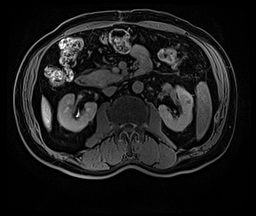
Liver MRI in the hepatobiliary phase after gadoxetic acid, axial image.
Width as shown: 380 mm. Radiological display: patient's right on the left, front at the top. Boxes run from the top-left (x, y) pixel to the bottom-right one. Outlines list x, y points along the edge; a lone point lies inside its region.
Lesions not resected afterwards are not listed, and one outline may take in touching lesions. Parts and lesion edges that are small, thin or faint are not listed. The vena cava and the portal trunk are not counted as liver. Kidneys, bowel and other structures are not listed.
Liver: outline 43,97 46,100 46,101 49,106 49,109 50,110 50,125 49,126 49,128 48,128 45,125 44,121 43,120 42,107 41,106 42,98. The spleen lies at outline 200,83 203,83 205,85 209,96 209,122 205,134 200,139 198,139 196,137 198,109 197,87. The right paraspinal muscle group occupies outline 108,137 115,142 118,140 122,140 126,144 126,151 121,157 120,161 118,163 109,165 107,168 88,168 81,164 80,156 84,152 95,148. The left paraspinal muscle group is seen at outline 147,136 152,137 159,144 162,144 173,150 175,153 175,162 167,167 155,167 140,159 137,153 135,152 133,142 139,139 143,141.
No lesion that was later resected is cut by this slice.